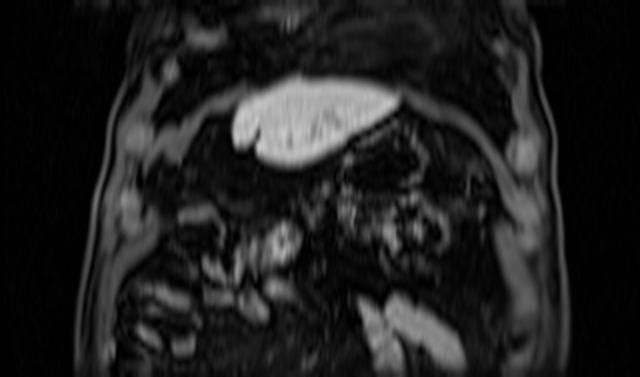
Gd-EOB-DTPA MRI, hepatobiliary phase, before liver resection, coronal reconstruction from the axial series.
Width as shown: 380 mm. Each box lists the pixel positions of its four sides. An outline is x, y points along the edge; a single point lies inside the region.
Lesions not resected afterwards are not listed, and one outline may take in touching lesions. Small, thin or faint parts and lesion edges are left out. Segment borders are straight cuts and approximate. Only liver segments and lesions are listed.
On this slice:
- Segment 2: (331, 100)
- Segment 3: (284, 147)
- Segment 4: (256, 106)
This slice passes through no resected lesion.